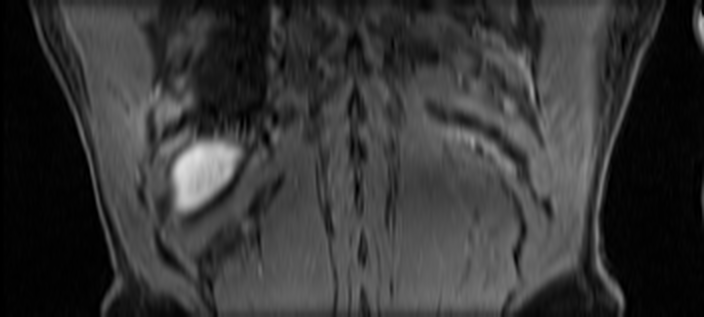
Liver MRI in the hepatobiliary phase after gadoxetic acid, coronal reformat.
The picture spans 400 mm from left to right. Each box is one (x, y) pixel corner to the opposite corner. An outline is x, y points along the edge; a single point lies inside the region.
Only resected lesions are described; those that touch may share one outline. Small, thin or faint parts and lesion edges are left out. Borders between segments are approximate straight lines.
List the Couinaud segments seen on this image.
Segment VI.
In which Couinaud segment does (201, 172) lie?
Segment VI.
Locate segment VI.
(174, 148) to (233, 205).